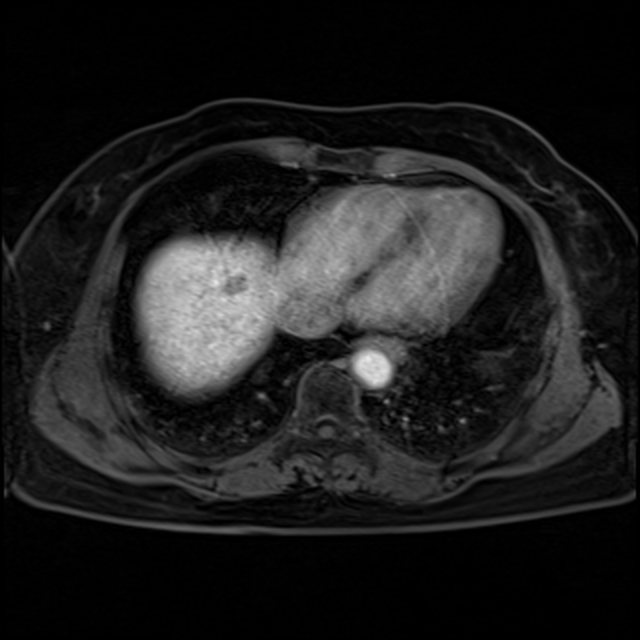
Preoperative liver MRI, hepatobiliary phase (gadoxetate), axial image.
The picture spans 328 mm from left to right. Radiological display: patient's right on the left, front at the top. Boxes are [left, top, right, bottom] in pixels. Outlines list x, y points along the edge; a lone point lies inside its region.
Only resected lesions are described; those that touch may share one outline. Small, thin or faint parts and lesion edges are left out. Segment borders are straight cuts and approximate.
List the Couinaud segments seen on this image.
Segments IV, VII and VIII.
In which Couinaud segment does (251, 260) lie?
Segment IV.
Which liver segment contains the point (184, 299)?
Segment VIII.
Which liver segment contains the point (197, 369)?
Segment VII.